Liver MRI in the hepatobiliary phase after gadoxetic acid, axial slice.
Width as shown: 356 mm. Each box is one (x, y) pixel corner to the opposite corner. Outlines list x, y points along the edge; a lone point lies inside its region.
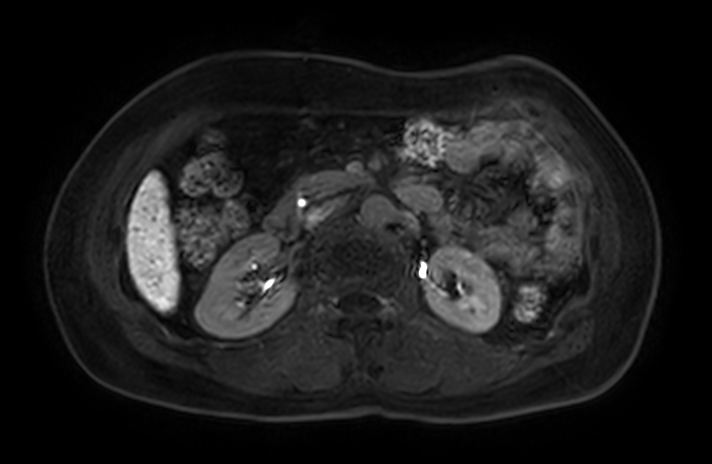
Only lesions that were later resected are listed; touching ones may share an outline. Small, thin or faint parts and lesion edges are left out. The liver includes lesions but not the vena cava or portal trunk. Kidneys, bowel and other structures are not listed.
The liver occupies (128, 174) to (177, 309). The right paraspinal muscle group (erector spinae) occupies (212, 334) to (357, 393). The left paraspinal muscle group (erector spinae) is seen at (374, 330) to (521, 393).